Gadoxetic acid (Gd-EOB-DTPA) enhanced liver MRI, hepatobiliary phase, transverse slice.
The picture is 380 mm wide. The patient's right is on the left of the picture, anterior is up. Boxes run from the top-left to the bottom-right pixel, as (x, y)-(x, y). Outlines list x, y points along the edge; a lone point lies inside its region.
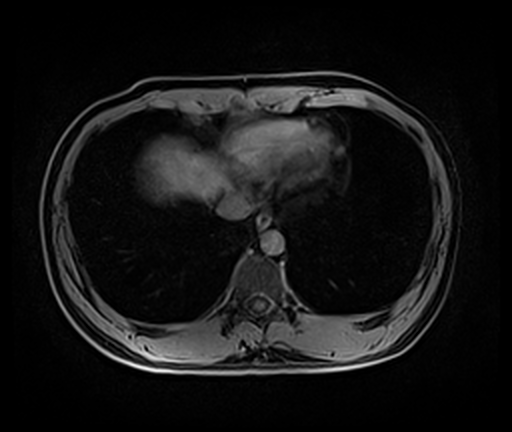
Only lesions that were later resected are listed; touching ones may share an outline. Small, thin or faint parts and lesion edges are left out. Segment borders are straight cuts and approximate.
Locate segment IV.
Outline (158, 144) (179, 146) (194, 154) (211, 158) (219, 170) (221, 185) (215, 191) (210, 191) (177, 165) (152, 153) (152, 148).
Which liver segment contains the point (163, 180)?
Segment VIII.
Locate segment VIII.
Outline (150, 152) (189, 174) (209, 190) (209, 195) (176, 195) (163, 199) (154, 197) (146, 189) (142, 179) (142, 164).
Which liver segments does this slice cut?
Segments IV and VIII.
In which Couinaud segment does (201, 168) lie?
Segment IV.